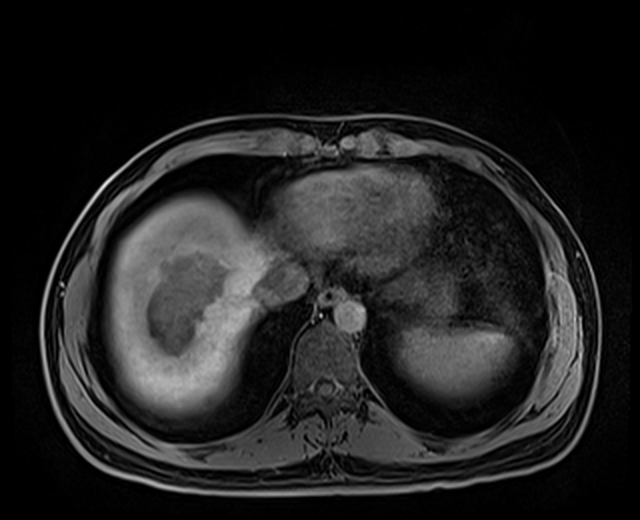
Hepatobiliary-phase MRI of the liver with Gd-EOB-DTPA, axial slice.
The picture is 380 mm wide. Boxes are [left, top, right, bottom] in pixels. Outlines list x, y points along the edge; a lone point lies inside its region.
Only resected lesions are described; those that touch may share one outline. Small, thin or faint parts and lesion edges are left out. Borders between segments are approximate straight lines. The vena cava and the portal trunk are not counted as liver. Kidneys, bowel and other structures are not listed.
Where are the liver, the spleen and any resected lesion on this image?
The liver is seen at outline 180,198 211,198 223,204 241,227 259,242 267,263 251,288 249,299 253,311 237,338 235,359 225,383 197,405 162,407 144,399 128,383 116,355 112,280 122,242 146,218. The spleen is seen at outline 410,332 423,332 430,340 453,340 474,332 503,332 509,338 509,351 505,359 481,381 467,387 440,387 412,375 406,367. The focal liver lesion is seen at outline 194,254 213,258 227,270 229,279 223,295 203,310 205,319 195,326 195,339 185,353 179,357 164,355 146,329 148,300 160,279 158,264 162,260 173,264, located in Couinaud segment VIII with extension into Couinaud segment VII, measuring 65 mm on this slice, hypointense to the surrounding liver.